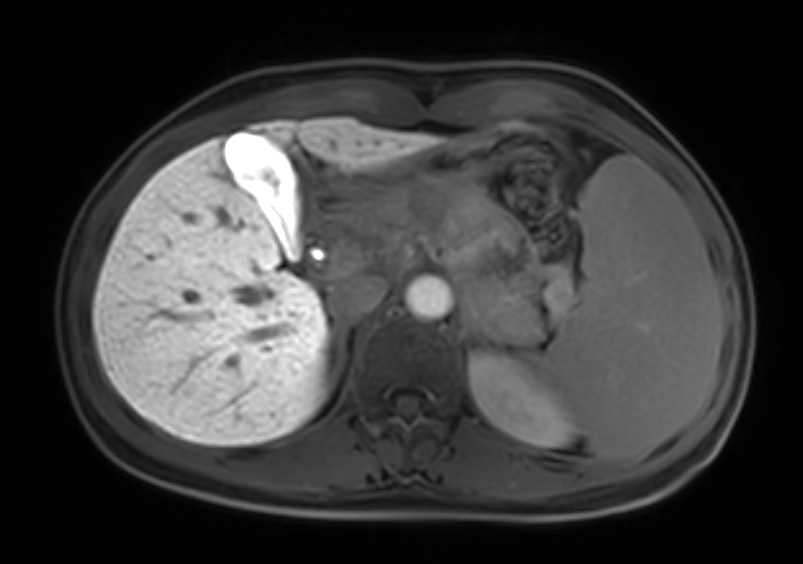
Gadoxetic acid (Gd-EOB-DTPA) enhanced liver MRI, hepatobiliary phase, axial image.
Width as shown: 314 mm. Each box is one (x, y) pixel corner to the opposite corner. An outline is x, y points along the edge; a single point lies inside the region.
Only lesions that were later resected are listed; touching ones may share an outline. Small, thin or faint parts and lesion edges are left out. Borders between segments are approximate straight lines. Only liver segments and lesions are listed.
Couinaud segment III: (346, 142). Couinaud segment V is seen at (190, 240). Couinaud segment VI: (241, 376).
No resected lesion lies on this slice.